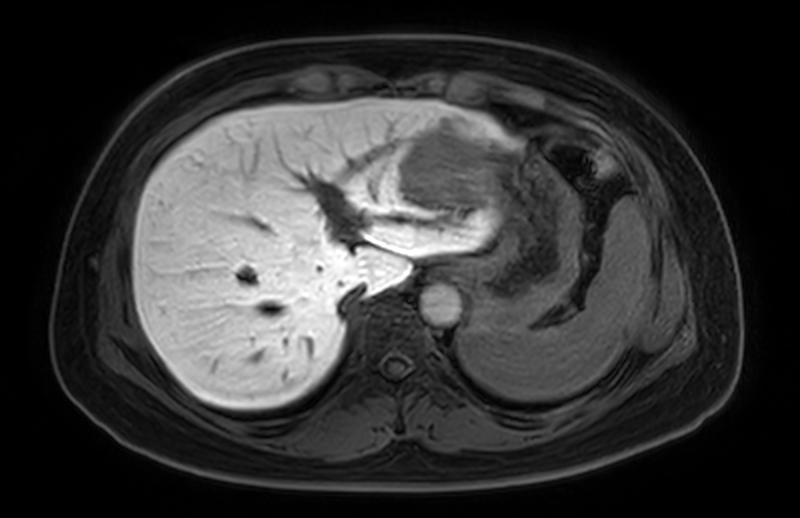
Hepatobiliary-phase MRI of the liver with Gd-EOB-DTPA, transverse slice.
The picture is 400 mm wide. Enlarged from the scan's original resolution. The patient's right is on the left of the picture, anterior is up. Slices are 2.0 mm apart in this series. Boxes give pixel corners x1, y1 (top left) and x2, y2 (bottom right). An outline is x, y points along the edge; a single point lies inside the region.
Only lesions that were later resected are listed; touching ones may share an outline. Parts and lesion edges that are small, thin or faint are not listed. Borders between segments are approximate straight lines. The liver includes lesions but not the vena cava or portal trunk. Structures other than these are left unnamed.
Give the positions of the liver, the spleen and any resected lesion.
The liver is seen at x1=132 y1=98 x2=525 y2=407. The spleen is seen at outline 622,200 633,200 643,212 647,269 635,309 605,365 581,385 551,395 510,395 480,381 460,357 462,334 466,330 543,334 579,316 600,279 606,234. Liver lesion: x1=396 y1=116 x2=505 y2=219, located in S3, 57 mm across on this slice, darker than the surrounding parenchyma.